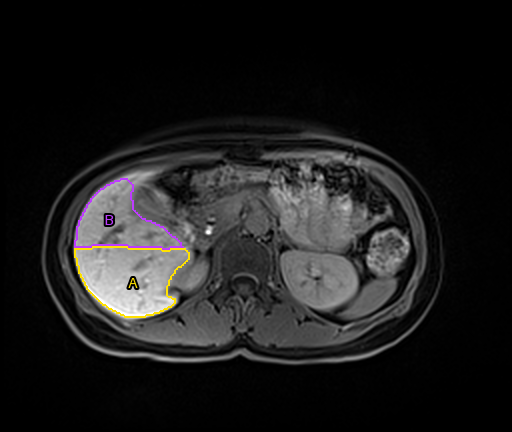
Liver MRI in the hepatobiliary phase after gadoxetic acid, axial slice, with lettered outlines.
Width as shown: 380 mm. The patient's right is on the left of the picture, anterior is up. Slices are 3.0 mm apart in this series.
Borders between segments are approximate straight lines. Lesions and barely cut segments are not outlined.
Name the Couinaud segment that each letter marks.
A: S6
B: S5